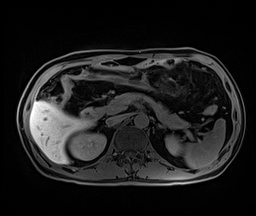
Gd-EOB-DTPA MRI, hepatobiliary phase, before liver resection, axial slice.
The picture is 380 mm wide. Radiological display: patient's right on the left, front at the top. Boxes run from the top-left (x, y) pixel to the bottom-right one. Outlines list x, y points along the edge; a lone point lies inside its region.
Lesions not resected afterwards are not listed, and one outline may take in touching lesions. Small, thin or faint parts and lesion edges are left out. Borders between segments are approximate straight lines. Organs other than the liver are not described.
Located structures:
- Segment 5: (30, 101) to (89, 139)
- Segment 6: (35, 134) to (69, 163)
No lesion that was later resected is cut by this slice.